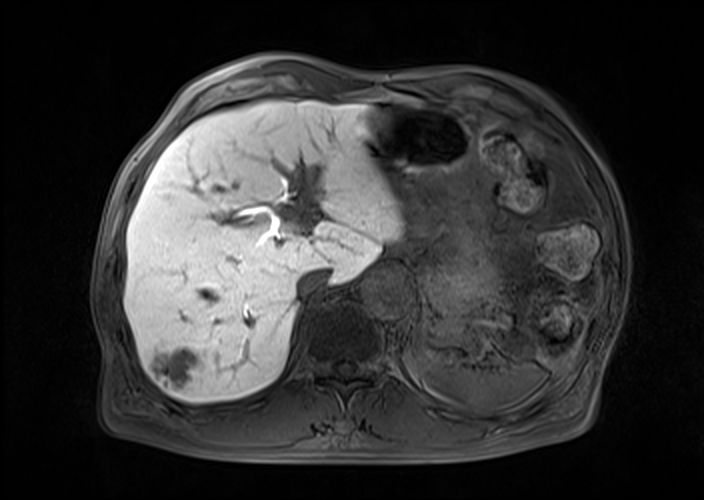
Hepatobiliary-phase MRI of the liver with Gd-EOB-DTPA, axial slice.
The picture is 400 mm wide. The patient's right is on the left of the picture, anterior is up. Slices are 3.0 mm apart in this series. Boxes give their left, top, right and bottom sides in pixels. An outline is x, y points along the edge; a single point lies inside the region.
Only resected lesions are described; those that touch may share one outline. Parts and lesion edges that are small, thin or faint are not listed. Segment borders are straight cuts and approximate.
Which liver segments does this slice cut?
S1, S2, S4, S7 and S8.
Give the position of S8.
Outline (170, 144) (273, 212) (274, 218) (297, 226) (299, 235) (303, 236) (299, 238) (299, 247) (307, 268) (299, 285) (126, 285) (128, 220) (148, 174).
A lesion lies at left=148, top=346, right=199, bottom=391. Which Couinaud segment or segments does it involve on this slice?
S7.
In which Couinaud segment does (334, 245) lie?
S1.